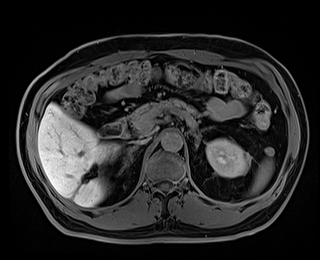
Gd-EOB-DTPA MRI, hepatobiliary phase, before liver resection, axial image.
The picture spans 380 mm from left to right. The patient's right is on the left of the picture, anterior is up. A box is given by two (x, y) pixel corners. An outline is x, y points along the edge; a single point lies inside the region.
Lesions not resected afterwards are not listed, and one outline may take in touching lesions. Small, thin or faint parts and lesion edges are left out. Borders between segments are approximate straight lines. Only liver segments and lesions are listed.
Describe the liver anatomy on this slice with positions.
S5 lies at outline (50, 104) (54, 104) (69, 118) (91, 130) (97, 141) (110, 149) (109, 153) (107, 155) (46, 173) (38, 150) (38, 133) (45, 111). S6 occupies outline (108, 155) (101, 162) (94, 162) (80, 179) (82, 184) (86, 184) (92, 180) (98, 180) (104, 187) (105, 191) (103, 197) (91, 206) (80, 205) (75, 202) (71, 196) (66, 197) (59, 193) (47, 175) (47, 173).
No lesion that was later resected is cut by this slice.